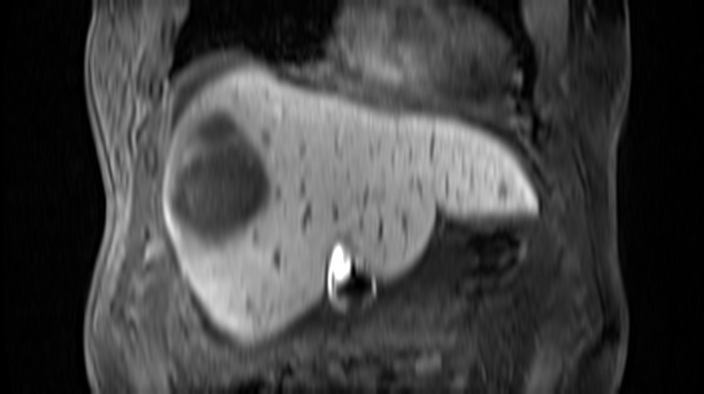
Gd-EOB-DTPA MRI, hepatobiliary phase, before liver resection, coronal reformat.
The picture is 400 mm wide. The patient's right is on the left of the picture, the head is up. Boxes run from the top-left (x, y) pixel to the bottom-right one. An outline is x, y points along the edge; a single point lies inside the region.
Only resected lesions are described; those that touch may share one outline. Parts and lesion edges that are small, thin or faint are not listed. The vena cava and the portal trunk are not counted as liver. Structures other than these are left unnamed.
{"liver": "(160, 68) to (539, 344)", "liver lesion": "(168, 111) to (271, 251); longest diameter 84 mm here; hypointense to the surrounding liver"}